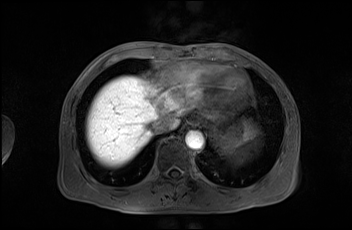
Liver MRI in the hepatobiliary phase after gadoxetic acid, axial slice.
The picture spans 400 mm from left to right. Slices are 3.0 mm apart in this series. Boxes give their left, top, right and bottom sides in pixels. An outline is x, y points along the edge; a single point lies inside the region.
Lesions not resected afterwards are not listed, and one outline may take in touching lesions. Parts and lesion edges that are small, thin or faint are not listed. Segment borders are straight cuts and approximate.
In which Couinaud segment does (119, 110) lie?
Segment VIII.
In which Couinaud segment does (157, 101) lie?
Segment IV.
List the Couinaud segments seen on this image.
Segments II, IV, VII and VIII.
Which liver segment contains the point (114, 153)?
Segment VII.